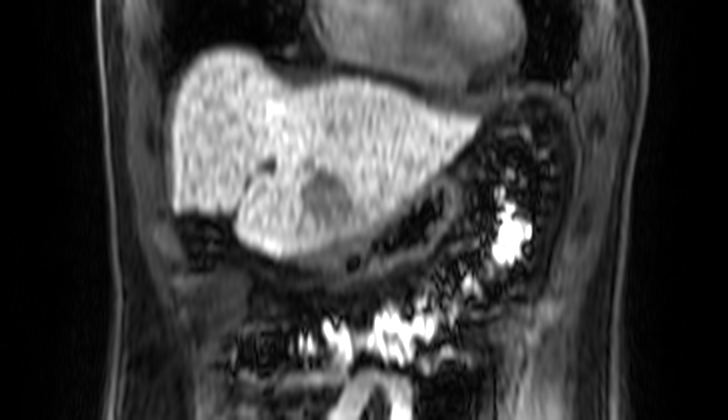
Liver MRI in the hepatobiliary phase after gadoxetic acid, coronal reformat.
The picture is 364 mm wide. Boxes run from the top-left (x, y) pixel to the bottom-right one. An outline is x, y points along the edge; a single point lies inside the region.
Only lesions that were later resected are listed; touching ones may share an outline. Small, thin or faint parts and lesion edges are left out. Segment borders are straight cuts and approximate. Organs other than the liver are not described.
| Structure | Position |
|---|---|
| S2 | (342, 103) |
| S3 | (325, 184) |
| S4 | (230, 108) |
| liver lesion | (300, 168) to (353, 227); lying in S3; measuring 32 mm on this slice; hypointense to the surrounding liver |